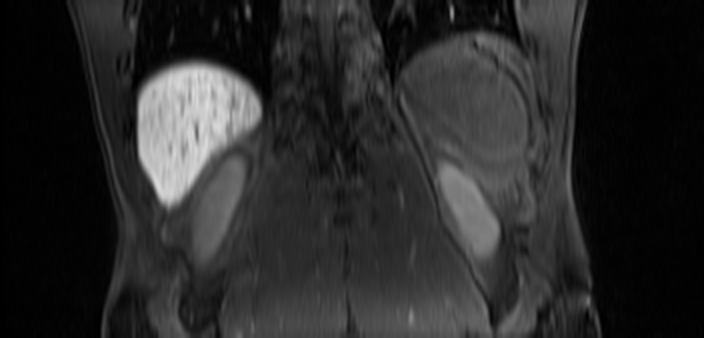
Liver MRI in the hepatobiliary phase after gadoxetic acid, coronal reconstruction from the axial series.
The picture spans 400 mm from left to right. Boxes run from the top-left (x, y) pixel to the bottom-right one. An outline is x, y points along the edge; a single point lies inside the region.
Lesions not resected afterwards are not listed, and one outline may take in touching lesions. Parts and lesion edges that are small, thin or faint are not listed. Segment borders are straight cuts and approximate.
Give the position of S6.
Outline 138,111 259,111 259,120 248,131 231,136 222,147 211,152 181,199 167,205 160,199 138,151.
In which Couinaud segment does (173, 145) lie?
S6.
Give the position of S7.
Outline 177,63 212,63 215,69 236,74 253,91 259,101 259,110 138,110 142,91 150,80 165,69 174,69.
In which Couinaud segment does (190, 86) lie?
S7.
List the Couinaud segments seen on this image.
S6 and S7.